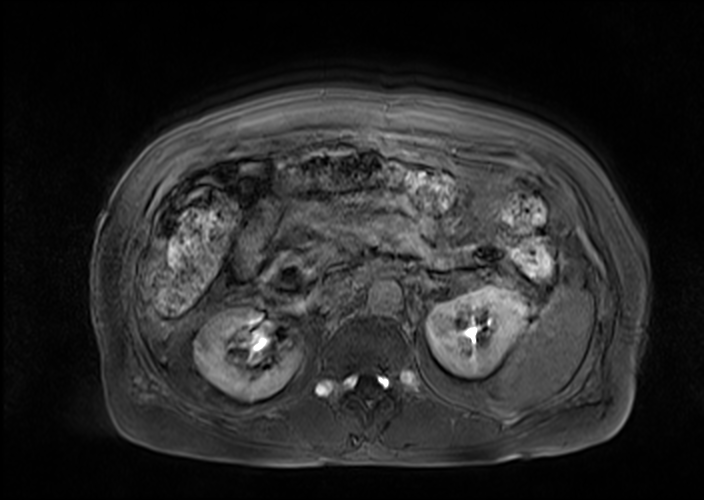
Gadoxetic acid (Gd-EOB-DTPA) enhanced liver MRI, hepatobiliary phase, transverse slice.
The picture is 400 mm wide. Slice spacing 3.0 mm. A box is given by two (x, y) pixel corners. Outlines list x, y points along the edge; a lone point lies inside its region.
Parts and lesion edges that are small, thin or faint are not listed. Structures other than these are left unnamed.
The spleen lies at outline (570, 292) (583, 300) (587, 314) (583, 345) (579, 346) (575, 363) (543, 395) (504, 395) (502, 374) (506, 366) (526, 345) (526, 340) (533, 338) (536, 330) (542, 327) (544, 316). The right paraspinal muscle group is seen at (314, 424). The left paraspinal muscle group is seen at (428, 423).